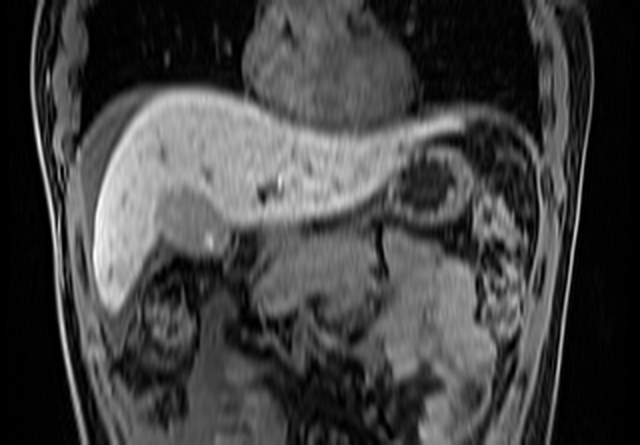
Gadoxetic acid (Gd-EOB-DTPA) enhanced liver MRI, hepatobiliary phase, coronal reformatted image.
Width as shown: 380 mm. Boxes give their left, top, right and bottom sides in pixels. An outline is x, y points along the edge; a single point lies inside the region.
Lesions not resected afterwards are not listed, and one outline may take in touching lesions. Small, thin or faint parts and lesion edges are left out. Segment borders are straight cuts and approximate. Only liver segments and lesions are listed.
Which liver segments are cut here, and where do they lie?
Segment II is seen at outline (435, 111) (460, 111) (463, 125) (416, 141) (374, 191) (282, 191) (294, 170) (301, 131) (368, 137) (371, 131) (423, 121). Segment III occupies outline (281, 192) (368, 192) (369, 195) (354, 206) (347, 206) (345, 211) (331, 211) (329, 216) (305, 216) (303, 221) (285, 221) (282, 227) (273, 227) (270, 221) (262, 221) (264, 208) (271, 197) (278, 197). Segment IV lies at outline (185, 86) (248, 101) (299, 132) (287, 180) (282, 186) (257, 188) (263, 216) (256, 227) (235, 227) (204, 196) (186, 191) (176, 150) (180, 122) (170, 99) (170, 91). Segment V occupies outline (99, 202) (157, 202) (155, 241) (139, 259) (141, 266) (137, 276) (131, 279) (129, 291) (121, 299) (116, 313) (109, 313) (104, 307) (94, 261) (94, 228). Segment VIII: outline (163, 91) (169, 91) (179, 122) (175, 150) (185, 191) (167, 191) (157, 201) (100, 201) (102, 183) (124, 132) (132, 125) (134, 117).